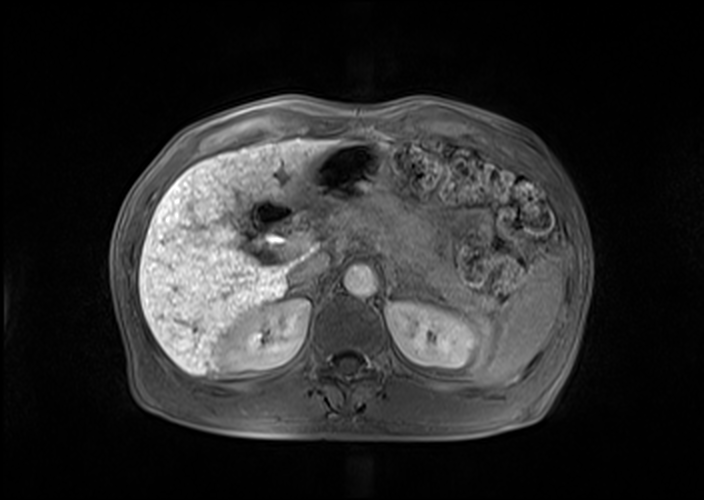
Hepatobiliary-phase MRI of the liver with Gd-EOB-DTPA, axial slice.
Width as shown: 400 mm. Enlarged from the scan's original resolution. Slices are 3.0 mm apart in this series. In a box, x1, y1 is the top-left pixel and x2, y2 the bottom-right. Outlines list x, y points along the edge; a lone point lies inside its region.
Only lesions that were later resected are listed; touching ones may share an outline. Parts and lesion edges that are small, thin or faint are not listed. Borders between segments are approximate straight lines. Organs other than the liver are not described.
Couinaud segment I lies at outline 314,242 319,242 319,247 307,259 302,259 297,265 294,265 289,271 282,271 278,267 278,266 285,266 288,262 291,262 296,256 301,256. Couinaud segment III: outline 288,140 339,140 341,143 316,155 301,173 290,173 282,163 278,147 278,144. Couinaud segment IV is seen at outline 264,144 277,144 279,148 281,165 275,172 279,184 277,195 224,205 186,173 196,164 220,154. Couinaud segment V: outline 184,174 201,184 220,204 229,206 225,217 233,230 233,247 260,266 281,271 142,309 138,278 146,234 158,204. Couinaud segment VI occupies outline 280,272 285,272 283,295 277,299 264,299 244,309 219,334 213,346 213,365 207,368 207,375 190,375 182,369 164,351 146,321 144,310.
No lesion that was later resected is cut by this slice.